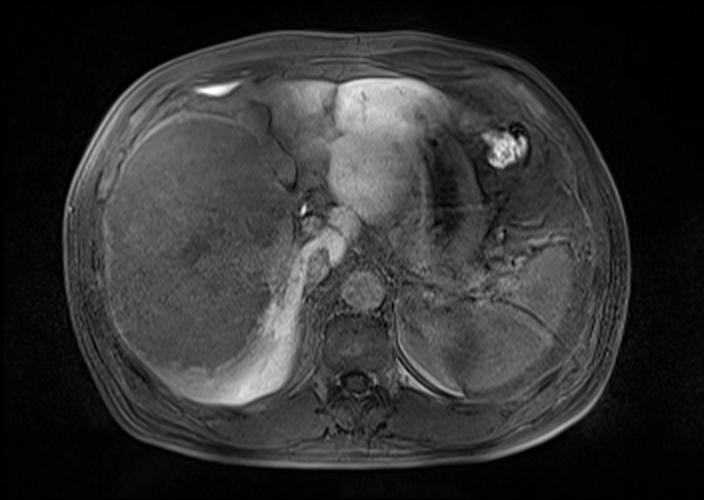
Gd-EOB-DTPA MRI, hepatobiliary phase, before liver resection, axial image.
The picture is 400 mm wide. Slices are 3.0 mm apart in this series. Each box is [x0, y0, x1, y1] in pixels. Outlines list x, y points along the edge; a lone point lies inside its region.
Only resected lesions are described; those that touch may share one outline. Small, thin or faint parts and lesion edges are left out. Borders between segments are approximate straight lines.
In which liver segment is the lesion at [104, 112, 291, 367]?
Segment V.
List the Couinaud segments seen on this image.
Segments I, III, IV, V and VI.
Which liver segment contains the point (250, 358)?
Segment VI (right posterior section, inferior).
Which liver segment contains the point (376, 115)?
Segment III (left lateral section, inferior).
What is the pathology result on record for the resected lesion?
Hepatocellular carcinoma.